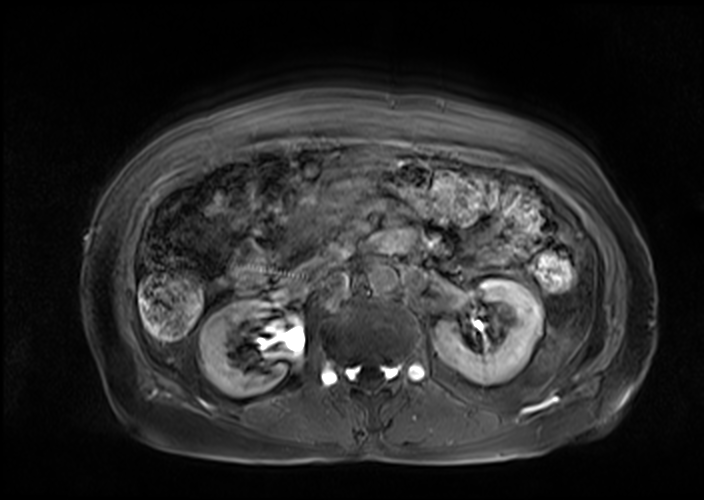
Liver MRI in the hepatobiliary phase after gadoxetic acid, transverse slice.
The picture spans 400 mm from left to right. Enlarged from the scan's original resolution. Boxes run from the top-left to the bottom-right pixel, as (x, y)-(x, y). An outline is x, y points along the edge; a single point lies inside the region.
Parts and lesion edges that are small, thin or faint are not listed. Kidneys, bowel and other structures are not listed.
Right paraspinal muscle group (erector spinae): (242, 394)-(363, 445). The left paraspinal muscle group (erector spinae) lies at (433, 418).